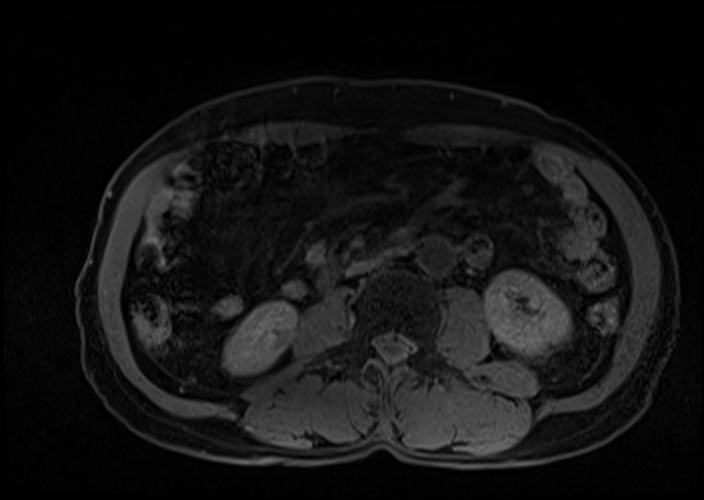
Gadoxetic acid (Gd-EOB-DTPA) enhanced liver MRI, hepatobiliary phase, axial slice.
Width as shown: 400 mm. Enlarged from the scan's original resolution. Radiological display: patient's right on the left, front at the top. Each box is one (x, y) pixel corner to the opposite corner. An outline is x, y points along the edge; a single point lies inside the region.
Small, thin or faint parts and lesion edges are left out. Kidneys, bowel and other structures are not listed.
The right paraspinal musculature is seen at (242, 372) to (373, 445). The left paraspinal musculature lies at (392, 378) to (523, 453).